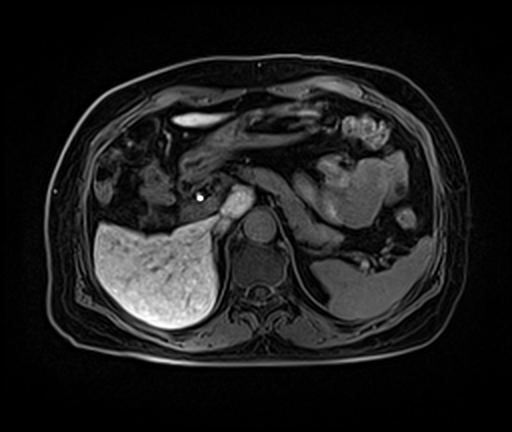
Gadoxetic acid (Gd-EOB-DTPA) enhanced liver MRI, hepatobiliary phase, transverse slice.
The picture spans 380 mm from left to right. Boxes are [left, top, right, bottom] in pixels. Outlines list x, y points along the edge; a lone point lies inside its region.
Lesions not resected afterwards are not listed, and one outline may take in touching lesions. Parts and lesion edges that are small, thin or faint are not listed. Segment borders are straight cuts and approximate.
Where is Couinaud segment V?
Outline 202,220 211,220 209,247 130,269 111,277 98,277 94,265 94,240 100,224 119,226 149,238 169,236 182,226.
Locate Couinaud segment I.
Outline 238,186 249,188 253,194 253,201 251,202 251,205 237,217 224,215 222,213 222,206 228,199 228,196 234,191 234,188 237,188.
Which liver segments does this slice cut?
Couinaud segments I, III, V and VI.
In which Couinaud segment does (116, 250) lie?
Couinaud segment V.
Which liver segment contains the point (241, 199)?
Couinaud segment I.